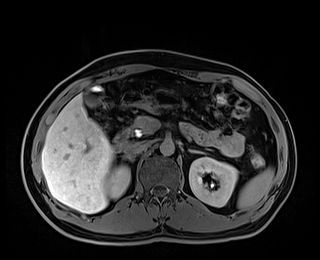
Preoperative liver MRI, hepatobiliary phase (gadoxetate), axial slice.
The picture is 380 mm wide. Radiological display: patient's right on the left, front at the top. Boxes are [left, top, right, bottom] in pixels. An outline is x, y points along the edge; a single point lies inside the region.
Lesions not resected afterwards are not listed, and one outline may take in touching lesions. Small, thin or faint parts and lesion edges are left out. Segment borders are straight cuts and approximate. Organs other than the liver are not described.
Anatomy and findings:
- Segment V (right anterior section, inferior): outline 72,99 81,105 86,116 101,131 108,142 111,155 42,165 42,153 48,131 60,112
- Segment VI (right posterior section, inferior): outline 107,156 111,156 111,159 102,179 103,194 106,200 106,204 103,208 90,213 83,212 60,201 52,194 43,171 43,165